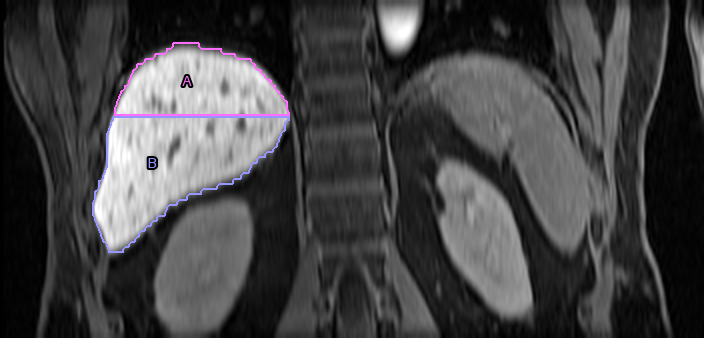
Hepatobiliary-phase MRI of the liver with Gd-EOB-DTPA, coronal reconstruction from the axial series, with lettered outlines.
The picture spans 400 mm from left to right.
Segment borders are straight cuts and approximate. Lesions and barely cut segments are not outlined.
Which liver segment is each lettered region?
A: segment VII
B: segment VI